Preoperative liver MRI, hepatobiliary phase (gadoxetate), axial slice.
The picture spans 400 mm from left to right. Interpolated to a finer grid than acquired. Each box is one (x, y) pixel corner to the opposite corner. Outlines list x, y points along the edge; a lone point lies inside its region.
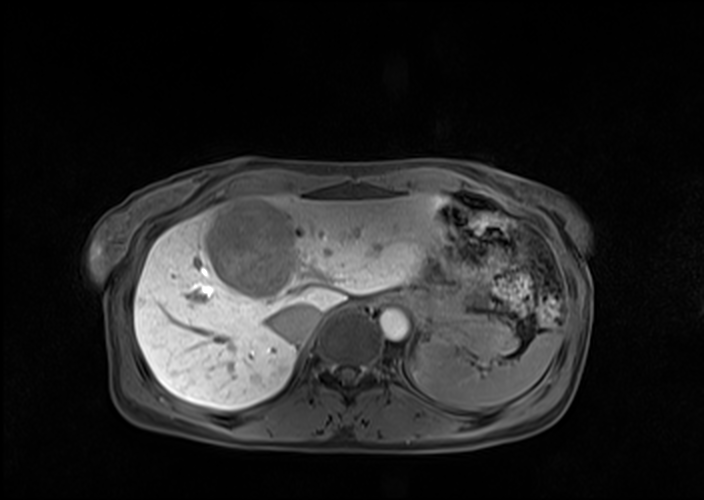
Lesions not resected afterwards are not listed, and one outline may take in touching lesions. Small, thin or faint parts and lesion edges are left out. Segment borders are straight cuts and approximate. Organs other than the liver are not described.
Segment 1: (320, 296). Segment 2: (372, 246). Segment 4 is seen at (277, 245). Segment 7 lies at (241, 376). Segment 8 is seen at (181, 312). The focal liver lesion is seen at (206, 198) to (297, 297), in segment 4, longest diameter 58 mm here, darker than the surrounding parenchyma.